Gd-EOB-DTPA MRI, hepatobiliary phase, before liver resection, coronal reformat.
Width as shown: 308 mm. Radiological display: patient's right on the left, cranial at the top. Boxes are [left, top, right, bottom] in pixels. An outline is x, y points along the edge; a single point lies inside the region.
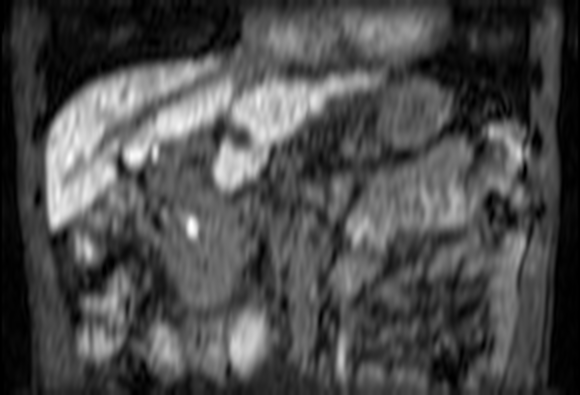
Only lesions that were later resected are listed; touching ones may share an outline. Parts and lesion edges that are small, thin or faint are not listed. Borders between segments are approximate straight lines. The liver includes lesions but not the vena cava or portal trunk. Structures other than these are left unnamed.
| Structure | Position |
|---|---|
| liver | outline 203,59 233,86 259,79 377,83 331,91 321,110 269,144 266,164 232,190 212,176 232,130 219,117 151,144 134,170 117,157 105,189 64,223 51,223 46,153 64,106 109,72 200,66 |
| lesion | outline 255,145 262,145 263,149 267,153 267,156 263,157 261,159 260,164 259,164 258,159 256,157 250,156 250,153 254,149; in segment I; measuring 10 mm on this slice |